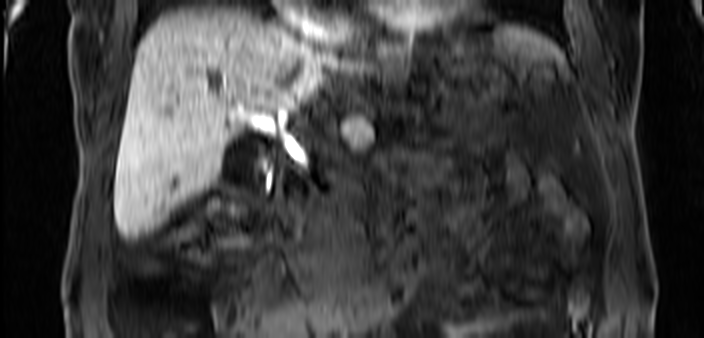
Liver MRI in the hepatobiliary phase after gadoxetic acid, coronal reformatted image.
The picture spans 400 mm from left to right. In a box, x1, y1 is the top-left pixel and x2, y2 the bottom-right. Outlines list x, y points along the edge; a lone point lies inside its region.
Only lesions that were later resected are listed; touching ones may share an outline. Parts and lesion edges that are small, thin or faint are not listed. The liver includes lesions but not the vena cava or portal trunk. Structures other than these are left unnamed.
The liver is seen at outline 192,0 240,5 264,26 286,32 303,48 326,53 339,63 362,63 363,67 360,73 333,73 322,89 288,110 251,115 225,143 221,167 210,184 179,200 162,221 127,237 116,220 114,186 136,54 155,21 and outline 349,116 362,116 369,122 373,135 366,147 351,147 342,135 342,122.
This slice passes through no resected lesion.